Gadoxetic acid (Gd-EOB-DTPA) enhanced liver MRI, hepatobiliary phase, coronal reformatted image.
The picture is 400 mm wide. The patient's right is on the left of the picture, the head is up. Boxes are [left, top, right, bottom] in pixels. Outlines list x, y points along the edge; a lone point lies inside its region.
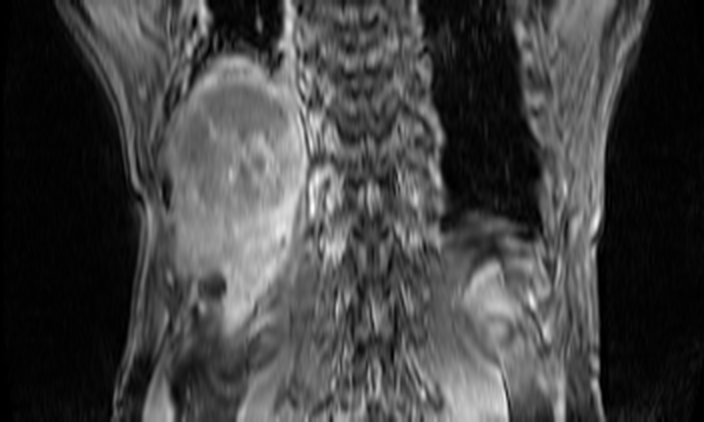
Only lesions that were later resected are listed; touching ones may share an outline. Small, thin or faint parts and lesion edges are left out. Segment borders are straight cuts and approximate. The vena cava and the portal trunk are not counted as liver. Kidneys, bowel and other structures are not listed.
The liver is seen at outline 225,53 240,53 253,69 280,74 289,85 307,159 297,186 301,199 291,241 271,280 273,288 259,296 236,331 222,330 228,323 220,320 220,310 202,309 204,291 178,241 174,170 168,162 180,135 182,106.